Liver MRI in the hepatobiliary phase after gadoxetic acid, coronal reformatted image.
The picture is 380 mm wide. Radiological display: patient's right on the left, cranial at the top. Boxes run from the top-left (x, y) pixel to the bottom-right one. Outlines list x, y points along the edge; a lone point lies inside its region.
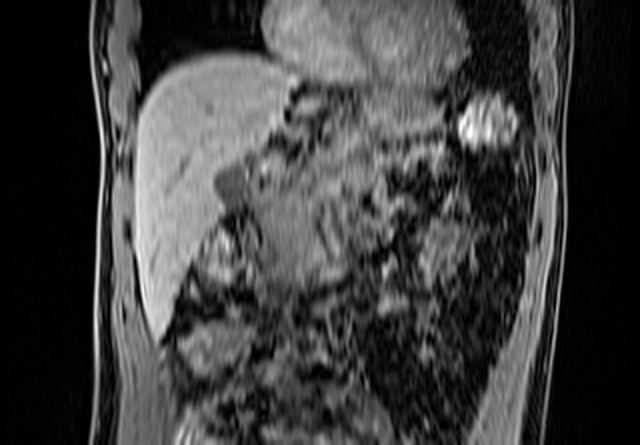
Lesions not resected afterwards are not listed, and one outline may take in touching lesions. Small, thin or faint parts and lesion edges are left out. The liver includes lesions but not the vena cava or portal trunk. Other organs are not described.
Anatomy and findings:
- Liver: outline 206,51 245,51 247,56 261,56 273,66 284,66 301,79 287,92 285,120 265,130 262,141 246,146 238,166 225,166 213,173 223,211 201,241 193,244 193,256 177,284 163,337 155,338 140,286 132,231 138,117 146,92 163,71 188,56 204,56 and point (345, 140)